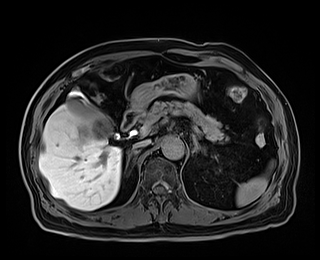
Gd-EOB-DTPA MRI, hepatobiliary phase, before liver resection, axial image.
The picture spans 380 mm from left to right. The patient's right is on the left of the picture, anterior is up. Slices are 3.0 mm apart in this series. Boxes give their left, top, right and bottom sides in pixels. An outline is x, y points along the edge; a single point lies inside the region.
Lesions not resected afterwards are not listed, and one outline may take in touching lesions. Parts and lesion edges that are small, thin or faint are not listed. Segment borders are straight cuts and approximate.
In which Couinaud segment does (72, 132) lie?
S5.
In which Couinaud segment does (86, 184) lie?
S6.
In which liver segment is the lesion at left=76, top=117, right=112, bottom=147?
S5.
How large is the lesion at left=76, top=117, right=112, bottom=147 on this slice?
About 50 mm.
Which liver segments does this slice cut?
S5 and S6.